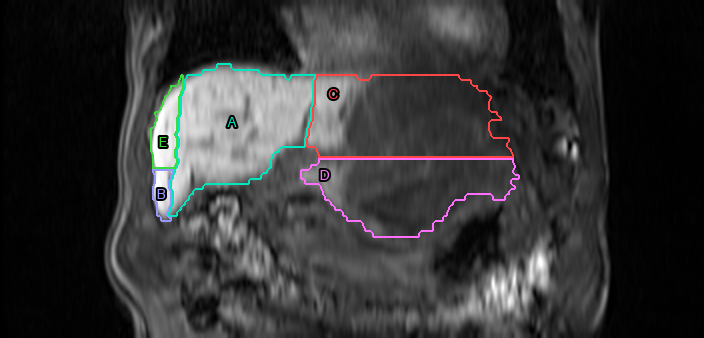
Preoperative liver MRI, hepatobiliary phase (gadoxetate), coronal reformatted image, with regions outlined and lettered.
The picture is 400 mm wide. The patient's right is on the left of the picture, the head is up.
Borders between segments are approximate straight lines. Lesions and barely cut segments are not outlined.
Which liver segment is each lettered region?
A: S4
B: S5
C: S2
D: S3
E: S8